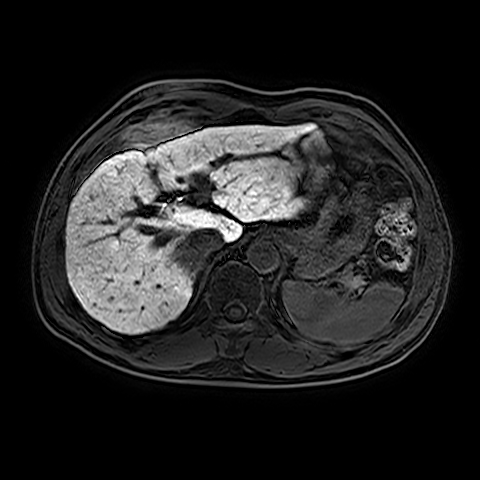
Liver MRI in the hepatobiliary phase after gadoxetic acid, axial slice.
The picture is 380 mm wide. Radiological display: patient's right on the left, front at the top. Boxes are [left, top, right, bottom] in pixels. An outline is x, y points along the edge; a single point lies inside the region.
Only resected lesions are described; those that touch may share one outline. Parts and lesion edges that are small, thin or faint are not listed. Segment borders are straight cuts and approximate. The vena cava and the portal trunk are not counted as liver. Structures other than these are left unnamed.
The liver is seen at outline 243,125 312,126 288,144 291,156 283,157 297,168 292,194 302,206 285,217 237,219 241,233 231,241 216,229 196,227 190,241 205,249 205,262 192,283 191,297 162,325 128,333 89,313 67,269 68,217 85,182 114,157 145,154 206,128. The spleen is seen at outline 287,280 307,285 314,290 338,290 346,302 355,302 375,285 387,283 401,292 402,300 386,324 368,337 345,343 321,343 307,337 292,320 283,299 282,285. The focal liver lesion is seen at outline 182,238 185,238 191,244 203,247 206,251 204,264 190,279 171,259 171,254 177,242, located in segment 6, measuring 34 mm on this slice, hypointense to the surrounding liver.